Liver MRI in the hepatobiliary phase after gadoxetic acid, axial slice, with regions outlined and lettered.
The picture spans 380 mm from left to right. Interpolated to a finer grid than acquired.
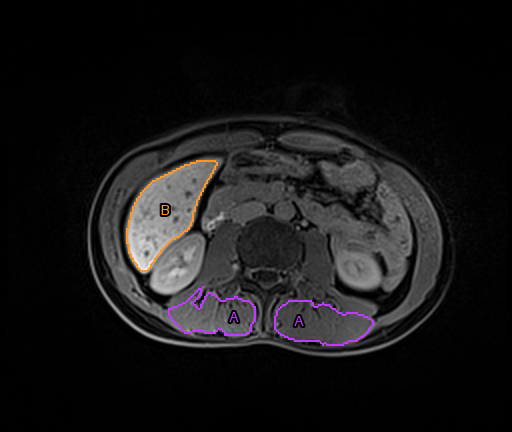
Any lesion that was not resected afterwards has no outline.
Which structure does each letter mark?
A: paraspinal muscle group
B: liver